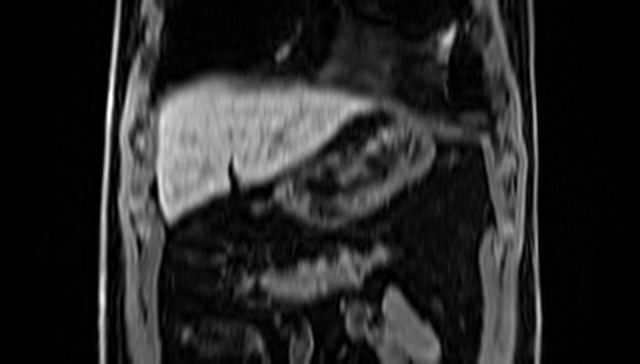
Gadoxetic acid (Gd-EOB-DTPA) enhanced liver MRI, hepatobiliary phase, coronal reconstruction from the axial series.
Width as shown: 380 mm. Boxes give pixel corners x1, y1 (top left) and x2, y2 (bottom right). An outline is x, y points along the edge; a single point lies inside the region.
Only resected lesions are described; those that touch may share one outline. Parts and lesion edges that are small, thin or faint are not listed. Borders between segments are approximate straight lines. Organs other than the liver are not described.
Segment 2: (301, 118). Segment 3 is seen at (255, 164). Segment 4 lies at (202, 129).
No lesion that was later resected is cut by this slice.